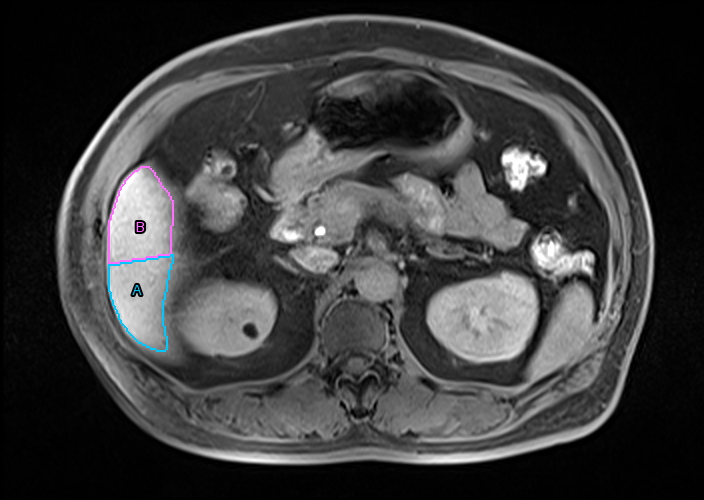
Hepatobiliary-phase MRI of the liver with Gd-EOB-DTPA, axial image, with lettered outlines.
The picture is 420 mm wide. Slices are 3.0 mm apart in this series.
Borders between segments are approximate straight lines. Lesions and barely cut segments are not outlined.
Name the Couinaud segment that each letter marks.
A: Couinaud segment VI
B: Couinaud segment V